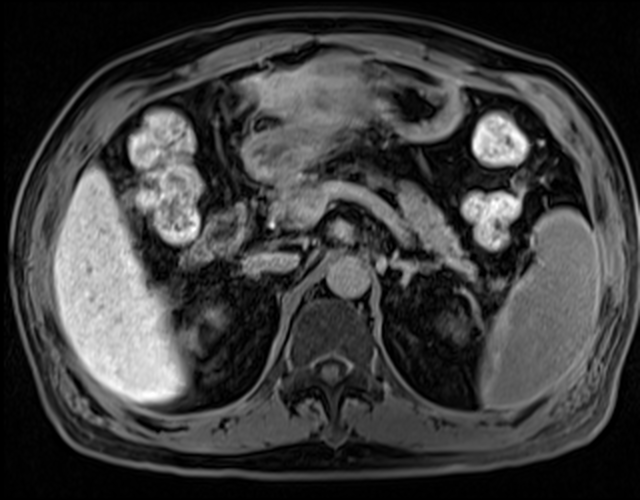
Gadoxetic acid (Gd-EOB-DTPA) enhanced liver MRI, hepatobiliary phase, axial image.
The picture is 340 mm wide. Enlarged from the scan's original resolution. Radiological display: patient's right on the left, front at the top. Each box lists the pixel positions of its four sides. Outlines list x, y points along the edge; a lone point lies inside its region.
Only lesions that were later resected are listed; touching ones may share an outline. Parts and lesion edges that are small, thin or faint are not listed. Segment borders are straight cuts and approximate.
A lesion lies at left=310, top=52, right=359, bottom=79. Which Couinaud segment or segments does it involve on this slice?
Segment 3.
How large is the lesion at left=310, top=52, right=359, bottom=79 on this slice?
About 27 mm.
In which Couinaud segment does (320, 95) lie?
Segment 3.
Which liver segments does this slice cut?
Segments 3, 5 and 6.